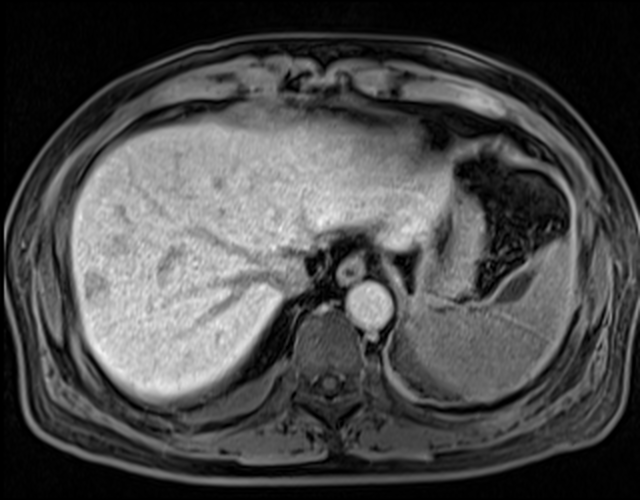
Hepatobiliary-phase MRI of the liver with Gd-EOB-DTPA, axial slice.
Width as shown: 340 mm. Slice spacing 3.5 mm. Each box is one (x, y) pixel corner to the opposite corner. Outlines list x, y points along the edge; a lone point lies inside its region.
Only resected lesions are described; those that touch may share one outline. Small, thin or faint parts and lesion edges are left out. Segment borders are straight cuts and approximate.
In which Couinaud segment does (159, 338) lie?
Segment VII.
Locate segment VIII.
Outline 100,164 198,228 267,265 255,277 78,285 72,273 72,214 84,182.
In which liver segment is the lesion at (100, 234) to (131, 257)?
Segment VIII.
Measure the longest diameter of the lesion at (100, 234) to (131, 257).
About 18 mm.
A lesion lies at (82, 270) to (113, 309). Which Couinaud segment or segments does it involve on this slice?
Segment VII with extension into segment VIII.
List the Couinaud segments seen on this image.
Segments I, II, IV, VII and VIII.
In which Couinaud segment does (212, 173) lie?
Segment IV.